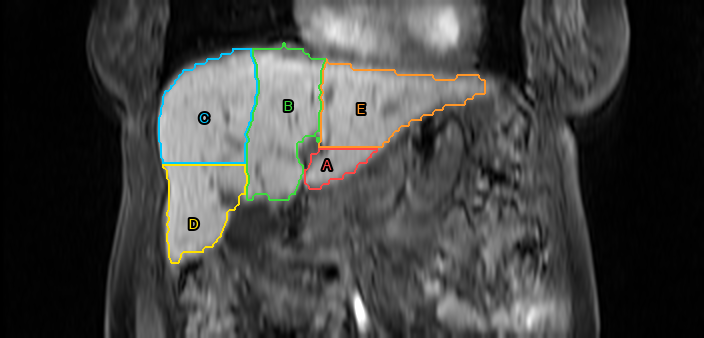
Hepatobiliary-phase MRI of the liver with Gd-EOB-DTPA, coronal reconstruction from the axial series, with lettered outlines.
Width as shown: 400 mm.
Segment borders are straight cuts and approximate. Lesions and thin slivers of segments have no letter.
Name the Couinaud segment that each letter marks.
A: Couinaud segment III
B: Couinaud segment IV
C: Couinaud segment VIII
D: Couinaud segment V
E: Couinaud segment II